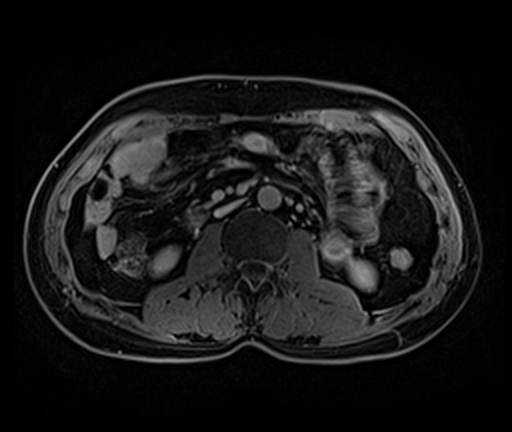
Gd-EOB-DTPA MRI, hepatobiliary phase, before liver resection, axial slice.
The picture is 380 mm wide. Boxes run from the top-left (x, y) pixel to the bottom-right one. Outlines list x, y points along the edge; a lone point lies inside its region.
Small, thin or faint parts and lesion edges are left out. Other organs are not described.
Right paraspinal muscle group (erector spinae): outline 192,286 202,294 219,292 222,298 231,296 241,302 239,323 231,337 216,339 213,335 200,335 197,331 162,335 148,327 146,312 150,308 167,304 174,298 189,300 192,297. The left paraspinal muscle group (erector spinae) occupies outline 300,294 307,294 310,300 315,300 322,306 351,310 361,316 361,331 353,337 337,341 322,341 317,335 286,335 281,339 266,335 258,317 258,304 268,298 297,300.